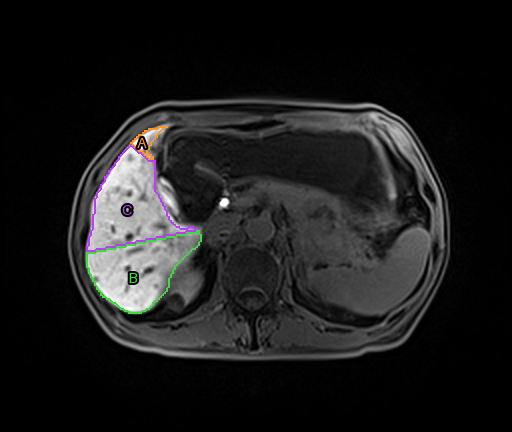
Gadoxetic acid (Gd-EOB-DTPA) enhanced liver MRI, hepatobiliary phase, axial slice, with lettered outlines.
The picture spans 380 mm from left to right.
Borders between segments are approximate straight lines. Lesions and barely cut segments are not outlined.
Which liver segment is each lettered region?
A: Couinaud segment IV
B: Couinaud segment VI
C: Couinaud segment V